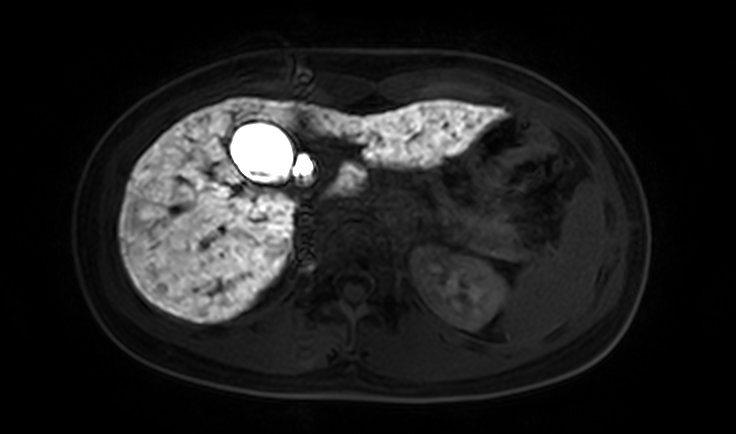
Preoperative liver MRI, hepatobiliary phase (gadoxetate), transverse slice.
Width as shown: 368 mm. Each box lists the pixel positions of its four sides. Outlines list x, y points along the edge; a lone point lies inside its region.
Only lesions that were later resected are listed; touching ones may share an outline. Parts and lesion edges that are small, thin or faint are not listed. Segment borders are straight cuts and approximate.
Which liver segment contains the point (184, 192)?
Segment V (right anterior section, inferior).
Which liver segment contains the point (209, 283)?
Segment VI (right posterior section, inferior).
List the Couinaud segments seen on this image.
Segments III, IV, V and VI.
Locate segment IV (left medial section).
Outline (240, 100) (281, 104) (285, 106) (289, 112) (287, 123) (285, 125) (280, 125) (275, 121) (268, 121) (267, 119) (248, 119) (247, 121) (240, 121) (234, 125) (218, 106) (225, 106) (230, 102) (239, 102).
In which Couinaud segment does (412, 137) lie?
Segment III (left lateral section, inferior).